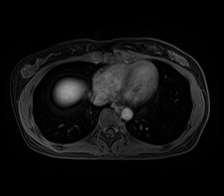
Gadoxetic acid (Gd-EOB-DTPA) enhanced liver MRI, hepatobiliary phase, axial slice.
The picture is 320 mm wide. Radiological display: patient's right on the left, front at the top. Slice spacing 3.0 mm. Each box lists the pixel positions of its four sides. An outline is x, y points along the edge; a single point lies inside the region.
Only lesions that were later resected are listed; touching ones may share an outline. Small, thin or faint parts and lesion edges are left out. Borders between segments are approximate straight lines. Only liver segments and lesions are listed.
Segment VIII (right anterior section, superior) lies at (68, 90).